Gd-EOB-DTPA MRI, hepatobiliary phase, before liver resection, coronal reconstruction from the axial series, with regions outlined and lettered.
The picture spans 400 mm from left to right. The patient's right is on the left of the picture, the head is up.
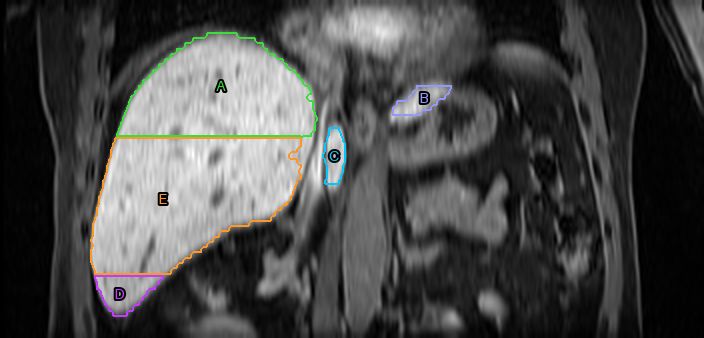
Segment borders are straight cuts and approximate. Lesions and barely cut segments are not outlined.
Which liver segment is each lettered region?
A: segment VIII (right anterior section, superior)
B: segment II (left lateral section, superior)
C: segment I (caudate lobe)
D: segment VI (right posterior section, inferior)
E: segment V (right anterior section, inferior)